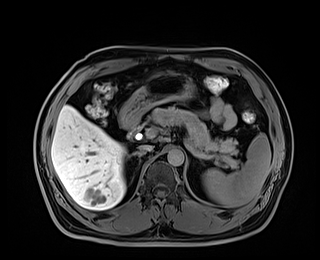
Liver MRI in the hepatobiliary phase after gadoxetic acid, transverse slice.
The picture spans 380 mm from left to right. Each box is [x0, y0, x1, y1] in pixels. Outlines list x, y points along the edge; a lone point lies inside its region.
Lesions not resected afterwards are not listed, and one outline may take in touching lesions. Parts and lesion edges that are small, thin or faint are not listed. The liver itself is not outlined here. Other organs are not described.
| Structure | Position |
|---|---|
| spleen | outline 261,134 266,138 269,148 268,167 261,185 250,198 240,203 224,203 216,200 206,189 204,184 205,174 213,170 222,173 224,176 228,176 241,171 248,160 250,147 |
| liver lesion | outline 88,187 92,187 94,190 99,189 102,195 105,196 108,194 109,196 106,198 106,201 102,204 97,203 95,206 91,206 91,201 90,200 89,202 85,202 83,198 84,192; 32 mm across on this slice |